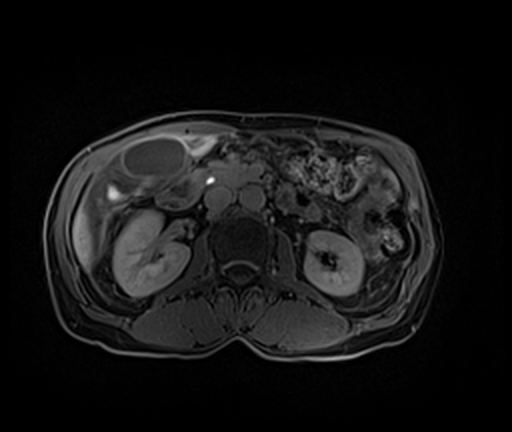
Liver MRI in the hepatobiliary phase after gadoxetic acid, axial slice.
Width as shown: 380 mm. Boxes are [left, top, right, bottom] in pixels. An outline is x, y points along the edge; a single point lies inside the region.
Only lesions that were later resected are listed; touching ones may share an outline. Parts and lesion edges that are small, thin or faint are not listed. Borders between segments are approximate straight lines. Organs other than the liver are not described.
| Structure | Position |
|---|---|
| segment VI | [76, 208, 91, 269] |